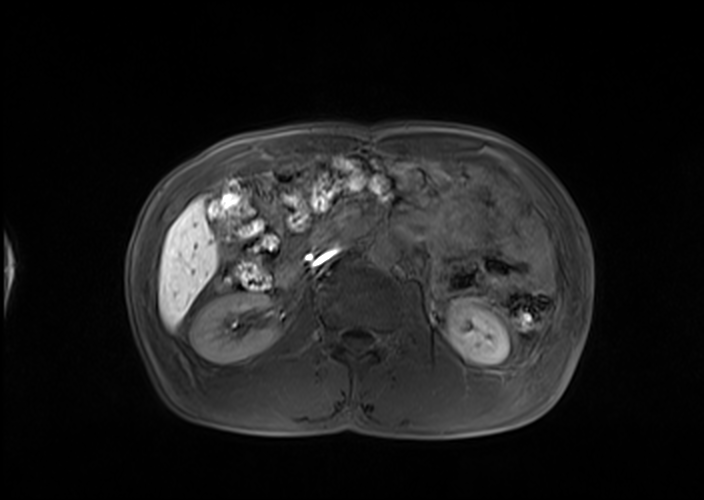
Gd-EOB-DTPA MRI, hepatobiliary phase, before liver resection, transverse slice.
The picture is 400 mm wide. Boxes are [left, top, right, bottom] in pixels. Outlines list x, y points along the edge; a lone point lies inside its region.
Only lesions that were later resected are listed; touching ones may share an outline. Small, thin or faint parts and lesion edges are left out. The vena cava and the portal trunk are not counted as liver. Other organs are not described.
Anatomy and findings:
- Liver: [158, 194, 219, 333]
- Right back muscle group (paraspinal): [204, 360, 347, 423]
- Left back muscle group (paraspinal): [362, 360, 501, 425]
No resected lesion lies on this slice.